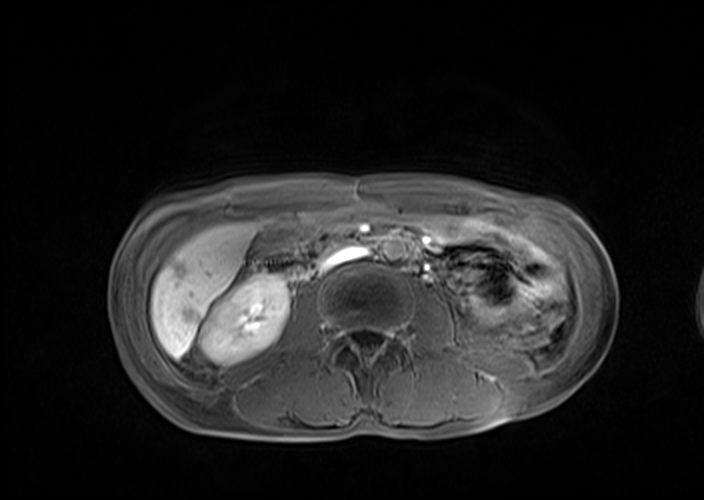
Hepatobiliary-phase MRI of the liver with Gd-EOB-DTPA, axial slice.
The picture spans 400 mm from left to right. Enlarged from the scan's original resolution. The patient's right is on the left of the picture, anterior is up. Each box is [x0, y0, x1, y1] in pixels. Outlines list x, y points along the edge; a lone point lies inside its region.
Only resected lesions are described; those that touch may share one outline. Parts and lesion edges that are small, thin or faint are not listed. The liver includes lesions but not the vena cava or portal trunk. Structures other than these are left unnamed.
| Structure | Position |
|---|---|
| liver | outline 228,222 259,222 259,231 247,240 243,263 239,264 233,281 205,310 189,349 179,359 174,359 164,349 154,329 152,284 174,252 200,234 |
| right paraspinal musculature | [232, 354, 361, 423] |
| left paraspinal musculature | [376, 362, 503, 421] |
| hepatic lesion | [174, 272, 185, 281]; measuring 7 mm on this slice; hypointense to the surrounding liver |